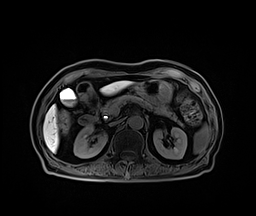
Gadoxetic acid (Gd-EOB-DTPA) enhanced liver MRI, hepatobiliary phase, axial image.
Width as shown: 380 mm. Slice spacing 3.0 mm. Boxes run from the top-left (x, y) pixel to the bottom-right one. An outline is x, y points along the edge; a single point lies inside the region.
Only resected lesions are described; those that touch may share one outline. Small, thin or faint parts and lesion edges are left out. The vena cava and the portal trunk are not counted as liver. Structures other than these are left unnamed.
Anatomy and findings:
- Liver: outline 53,105 55,106 55,125 57,132 57,146 54,152 48,147 44,138 43,130 46,114 and outline 118,81 130,81 131,83 116,92 110,94 106,94 101,91 101,89 103,87
- Spleen: outline 205,122 206,122 208,127 207,141 205,144 205,146 199,152 195,153 194,152 195,134 203,127 203,125 205,123
- Right paraspinal musculature: outline 101,162 111,162 111,164 115,168 118,166 122,167 123,174 86,174 77,169 77,168 82,166 91,166
- Left paraspinal musculature: outline 146,164 152,164 162,168 178,168 179,170 170,174 161,175 147,175 144,172 143,172 142,174 133,174 133,171 139,165 142,165 142,167 144,168
This slice passes through no resected lesion.